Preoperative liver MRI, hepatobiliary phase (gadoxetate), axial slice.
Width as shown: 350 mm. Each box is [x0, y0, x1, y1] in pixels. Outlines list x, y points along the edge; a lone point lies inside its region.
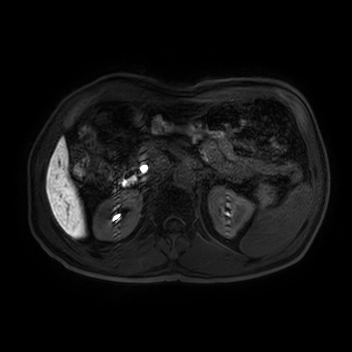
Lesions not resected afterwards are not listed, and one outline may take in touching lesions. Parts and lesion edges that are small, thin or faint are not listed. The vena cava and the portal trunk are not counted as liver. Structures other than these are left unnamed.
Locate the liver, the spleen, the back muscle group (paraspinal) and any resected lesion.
The liver occupies outline 62,136 64,136 64,140 68,147 69,178 75,189 73,190 81,210 84,225 84,234 77,237 69,234 55,217 46,187 48,168 53,152 58,144 58,140. The spleen is seen at outline 301,185 308,185 310,187 311,202 309,210 299,227 295,229 294,233 285,242 264,254 251,255 245,252 241,247 242,240 253,227 257,217 279,208 287,201 290,194. The right back muscle group (paraspinal) lies at (146, 255). The left back muscle group (paraspinal) is seen at outline 198,236 236,259 240,263 240,268 226,272 208,272 189,267 181,262 181,257 186,250 178,250 178,244 182,240 187,240 191,244.